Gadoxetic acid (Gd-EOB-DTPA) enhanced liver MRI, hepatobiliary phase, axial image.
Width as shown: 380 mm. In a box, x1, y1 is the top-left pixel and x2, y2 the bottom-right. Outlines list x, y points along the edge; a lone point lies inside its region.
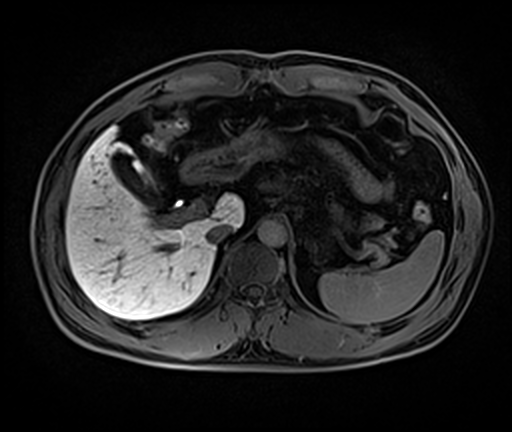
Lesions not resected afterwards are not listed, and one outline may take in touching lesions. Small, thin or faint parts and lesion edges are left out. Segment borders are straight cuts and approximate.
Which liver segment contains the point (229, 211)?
S1.
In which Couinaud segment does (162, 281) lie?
S6.
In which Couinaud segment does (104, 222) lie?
S5.
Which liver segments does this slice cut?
S1, S4, S5 and S6.